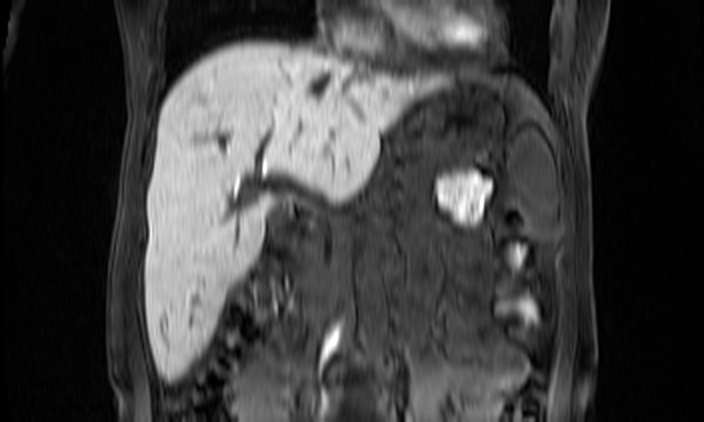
Gd-EOB-DTPA MRI, hepatobiliary phase, before liver resection, coronal reconstruction from the axial series.
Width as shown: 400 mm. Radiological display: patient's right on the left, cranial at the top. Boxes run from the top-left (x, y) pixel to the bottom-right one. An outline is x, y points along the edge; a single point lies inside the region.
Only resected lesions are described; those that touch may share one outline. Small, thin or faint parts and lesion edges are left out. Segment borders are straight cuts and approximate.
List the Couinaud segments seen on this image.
Segments I, II, IV, V and VIII.
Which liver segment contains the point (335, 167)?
Segment I.
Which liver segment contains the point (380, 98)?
Segment II.
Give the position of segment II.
Outline 345,63 352,63 363,74 452,74 453,77 444,89 415,94 409,109 403,110 393,125 378,136 376,131 368,130 364,117 352,104 342,104.
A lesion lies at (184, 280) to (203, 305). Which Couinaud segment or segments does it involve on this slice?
Segment V.
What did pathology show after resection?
Focal nodular hyperplasia.